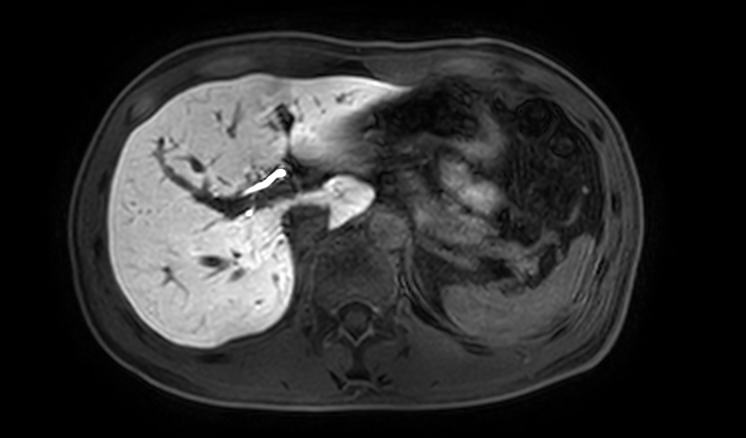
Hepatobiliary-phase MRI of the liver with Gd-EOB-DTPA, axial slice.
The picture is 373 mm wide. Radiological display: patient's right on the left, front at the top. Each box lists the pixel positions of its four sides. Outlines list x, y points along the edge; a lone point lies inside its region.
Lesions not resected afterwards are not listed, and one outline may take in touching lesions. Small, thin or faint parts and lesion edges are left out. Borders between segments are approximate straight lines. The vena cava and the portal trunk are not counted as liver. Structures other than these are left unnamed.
The liver is seen at left=110, top=72, right=409, bottom=347. The spleen occupies outline (586, 236) (591, 247) (575, 297) (551, 321) (531, 333) (505, 339) (480, 337) (468, 331) (444, 301) (450, 286) (483, 288) (484, 292) (497, 292) (504, 298) (515, 298) (528, 288) (543, 286) (552, 270) (568, 257) (572, 240).
This slice passes through no resected lesion.